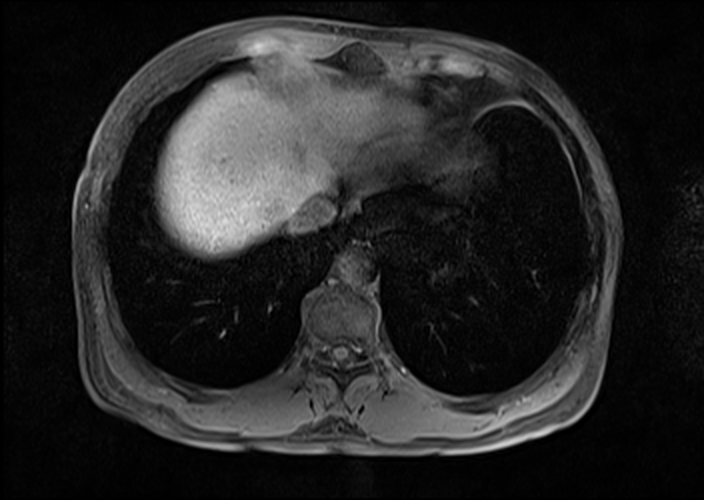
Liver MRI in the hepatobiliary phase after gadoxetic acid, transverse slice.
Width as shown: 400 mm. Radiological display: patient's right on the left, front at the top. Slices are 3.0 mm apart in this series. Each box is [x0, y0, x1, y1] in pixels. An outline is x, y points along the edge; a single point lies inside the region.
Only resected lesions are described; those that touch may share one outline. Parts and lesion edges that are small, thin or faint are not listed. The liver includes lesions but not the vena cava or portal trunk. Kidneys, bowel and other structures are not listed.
{"liver": "[160, 76, 375, 253]"}
This slice passes through no resected lesion.